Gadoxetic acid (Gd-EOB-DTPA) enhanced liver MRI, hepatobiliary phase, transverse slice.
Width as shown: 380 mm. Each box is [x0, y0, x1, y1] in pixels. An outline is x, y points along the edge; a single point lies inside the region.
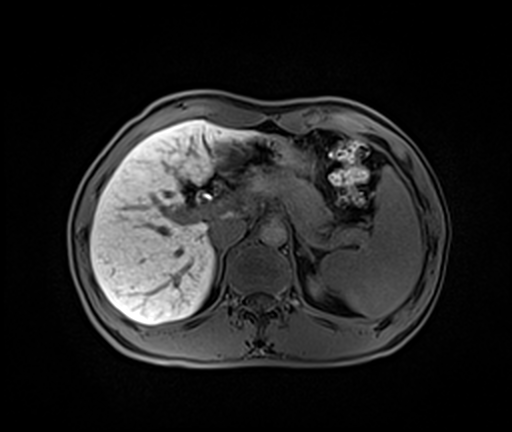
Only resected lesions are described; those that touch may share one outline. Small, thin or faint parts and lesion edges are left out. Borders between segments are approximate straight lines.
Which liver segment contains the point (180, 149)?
Segment IV.
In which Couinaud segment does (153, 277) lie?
Segment VI.
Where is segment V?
Outline 138,144 177,182 177,189 183,201 179,205 168,207 165,215 180,226 191,226 201,222 207,226 205,233 92,231 94,214 102,192 122,160.
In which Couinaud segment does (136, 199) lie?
Segment V.
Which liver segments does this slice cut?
Segments III, IV, V and VI.